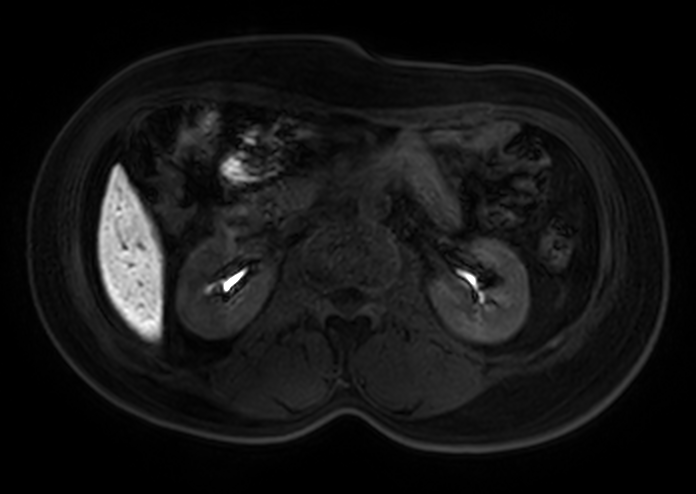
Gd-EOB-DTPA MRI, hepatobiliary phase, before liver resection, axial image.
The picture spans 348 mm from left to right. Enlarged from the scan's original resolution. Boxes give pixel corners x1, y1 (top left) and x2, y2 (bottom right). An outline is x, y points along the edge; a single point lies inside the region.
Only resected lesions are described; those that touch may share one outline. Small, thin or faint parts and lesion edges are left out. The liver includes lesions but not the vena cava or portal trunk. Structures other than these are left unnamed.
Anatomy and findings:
- Liver: x1=100 y1=164 x2=163 y2=343
- Right paraspinal muscle group: x1=212 y1=332 x2=331 y2=419
- Left paraspinal muscle group: x1=354 y1=332 x2=479 y2=409
This slice passes through no resected lesion.